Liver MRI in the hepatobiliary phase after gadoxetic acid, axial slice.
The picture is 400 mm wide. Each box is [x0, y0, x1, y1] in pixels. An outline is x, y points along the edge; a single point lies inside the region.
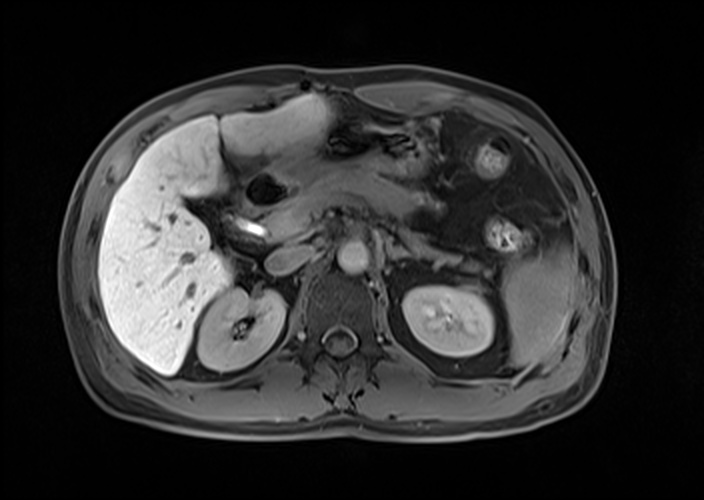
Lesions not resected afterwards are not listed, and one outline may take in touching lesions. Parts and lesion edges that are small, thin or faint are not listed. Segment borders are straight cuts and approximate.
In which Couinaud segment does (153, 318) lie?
Segment 6.
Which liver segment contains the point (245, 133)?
Segment 3.
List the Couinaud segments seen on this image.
Segments 3, 4, 5 and 6.